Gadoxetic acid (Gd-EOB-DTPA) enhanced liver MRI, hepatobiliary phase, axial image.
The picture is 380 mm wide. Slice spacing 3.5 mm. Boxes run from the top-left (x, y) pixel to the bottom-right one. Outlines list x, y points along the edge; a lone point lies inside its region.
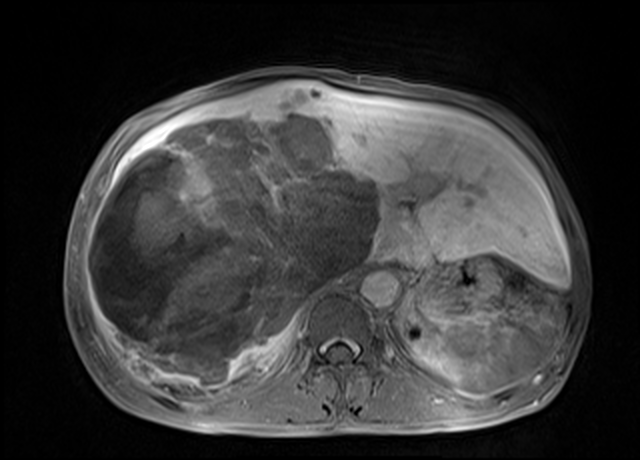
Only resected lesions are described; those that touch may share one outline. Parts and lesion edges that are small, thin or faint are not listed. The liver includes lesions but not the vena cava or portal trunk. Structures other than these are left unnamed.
Liver: (84, 80) to (567, 389). Spleen: (446, 306) to (561, 397). The liver lesion lies at (88, 112) to (379, 389), 182 mm across on this slice, darker than the surrounding parenchyma.